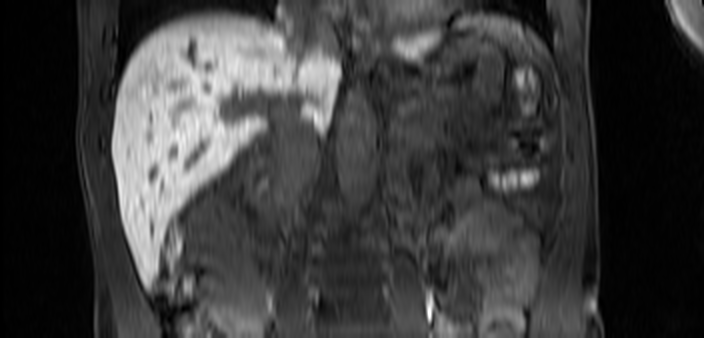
Gd-EOB-DTPA MRI, hepatobiliary phase, before liver resection, coronal reformat.
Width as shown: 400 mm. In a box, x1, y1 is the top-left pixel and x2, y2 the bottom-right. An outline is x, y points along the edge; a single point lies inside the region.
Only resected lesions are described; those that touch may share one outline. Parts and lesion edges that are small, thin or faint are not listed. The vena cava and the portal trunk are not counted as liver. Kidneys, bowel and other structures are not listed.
Anatomy and findings:
- Liver: outline 188,11 239,11 260,26 268,26 283,38 293,72 276,94 231,94 219,101 221,111 242,111 245,116 256,116 261,125 225,167 199,184 169,217 155,278 149,289 144,289 120,215 112,157 116,101 136,48 159,26 186,16 and box x1=294 y1=48 x2=339 y2=131 and box x1=394 y1=32 x2=437 y2=57